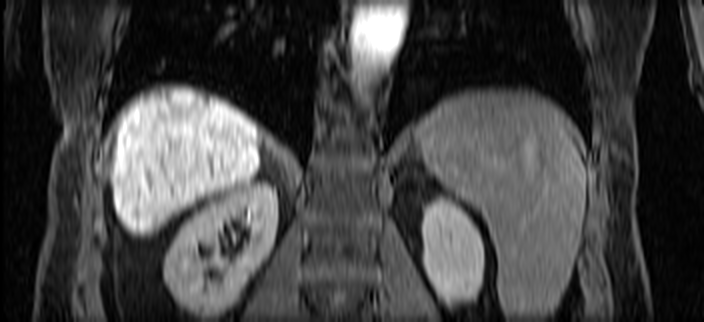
Preoperative liver MRI, hepatobiliary phase (gadoxetate), coronal reformatted image.
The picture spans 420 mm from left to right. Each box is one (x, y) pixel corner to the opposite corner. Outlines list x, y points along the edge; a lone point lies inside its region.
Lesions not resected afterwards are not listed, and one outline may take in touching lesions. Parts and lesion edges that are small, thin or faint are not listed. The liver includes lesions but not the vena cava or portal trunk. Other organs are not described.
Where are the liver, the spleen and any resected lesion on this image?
The liver lies at (110, 86) to (261, 235). Spleen: (418, 91) to (579, 321). Liver lesion: (164, 86) to (197, 115), measuring 21 mm on this slice.